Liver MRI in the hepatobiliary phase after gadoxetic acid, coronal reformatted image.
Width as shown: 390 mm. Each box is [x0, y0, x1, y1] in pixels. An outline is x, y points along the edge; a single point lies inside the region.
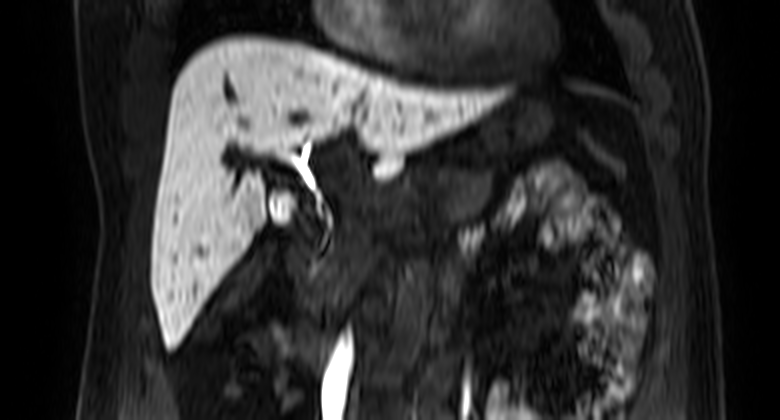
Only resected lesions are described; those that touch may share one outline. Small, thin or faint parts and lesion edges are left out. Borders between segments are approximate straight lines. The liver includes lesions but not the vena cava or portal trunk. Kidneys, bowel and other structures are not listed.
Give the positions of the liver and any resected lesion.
The liver lies at outline 223,36 298,40 381,80 515,90 462,131 403,151 386,183 372,174 380,161 352,142 356,131 233,159 235,168 263,169 261,222 167,355 150,286 150,225 162,194 168,105 196,53.
No lesion that was later resected is cut by this slice.